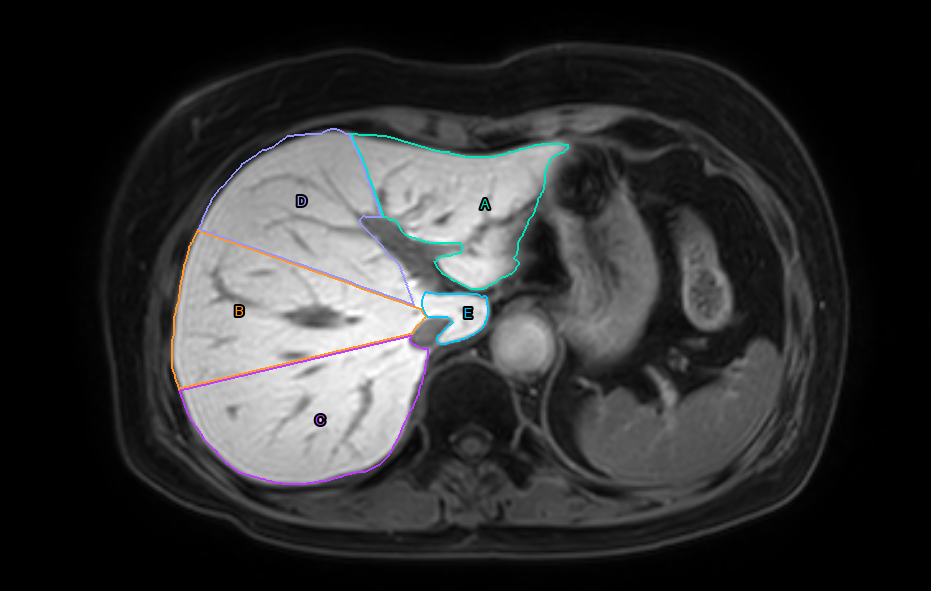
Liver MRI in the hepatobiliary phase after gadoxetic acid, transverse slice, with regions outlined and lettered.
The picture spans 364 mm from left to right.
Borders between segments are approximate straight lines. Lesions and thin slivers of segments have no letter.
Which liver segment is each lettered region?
A: Couinaud segment III
B: Couinaud segment VIII
C: Couinaud segment VII
D: Couinaud segment IV
E: Couinaud segment I